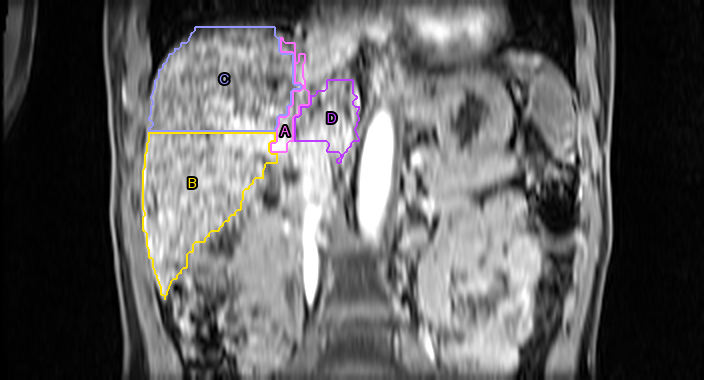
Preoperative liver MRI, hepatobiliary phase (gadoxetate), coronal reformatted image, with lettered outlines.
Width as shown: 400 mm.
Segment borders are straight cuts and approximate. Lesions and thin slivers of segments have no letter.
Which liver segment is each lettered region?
A: Couinaud segment IV
B: Couinaud segment V
C: Couinaud segment VIII
D: Couinaud segment I